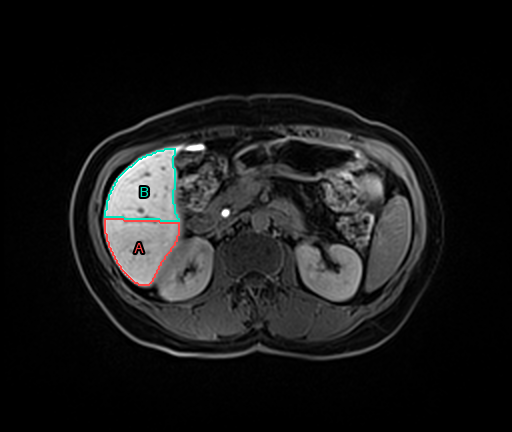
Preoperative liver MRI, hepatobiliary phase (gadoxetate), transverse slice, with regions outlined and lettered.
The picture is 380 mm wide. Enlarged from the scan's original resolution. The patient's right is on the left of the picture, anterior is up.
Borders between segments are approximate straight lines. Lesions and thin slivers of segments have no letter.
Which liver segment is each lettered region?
A: S6
B: S5